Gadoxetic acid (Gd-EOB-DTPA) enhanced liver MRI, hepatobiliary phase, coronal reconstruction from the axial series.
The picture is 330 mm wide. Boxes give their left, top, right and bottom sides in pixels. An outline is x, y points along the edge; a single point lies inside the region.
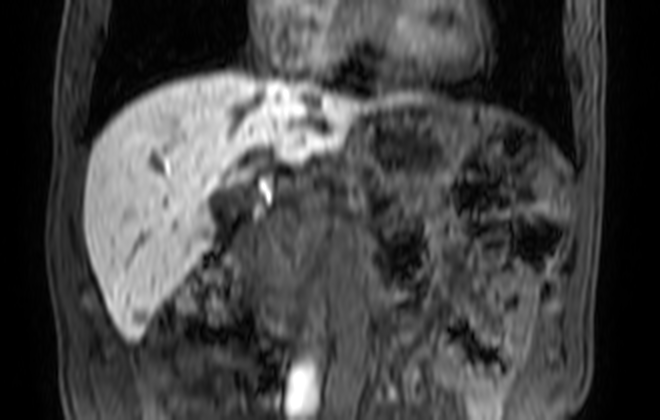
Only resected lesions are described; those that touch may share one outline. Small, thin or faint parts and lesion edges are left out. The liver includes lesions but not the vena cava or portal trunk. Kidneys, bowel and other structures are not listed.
Located structures:
- Liver: outline (199, 72) (234, 72) (257, 84) (302, 84) (325, 96) (336, 92) (358, 104) (359, 110) (336, 147) (315, 151) (300, 163) (279, 159) (268, 143) (249, 147) (205, 201) (211, 221) (207, 250) (159, 301) (139, 338) (127, 339) (108, 310) (86, 242) (84, 193) (90, 153) (110, 121) (129, 104) (171, 80) and point (393, 97)
- Liver lesion: left=132, top=308, right=149, bottom=327; longest diameter 10 mm here; hypointense relative to the liver